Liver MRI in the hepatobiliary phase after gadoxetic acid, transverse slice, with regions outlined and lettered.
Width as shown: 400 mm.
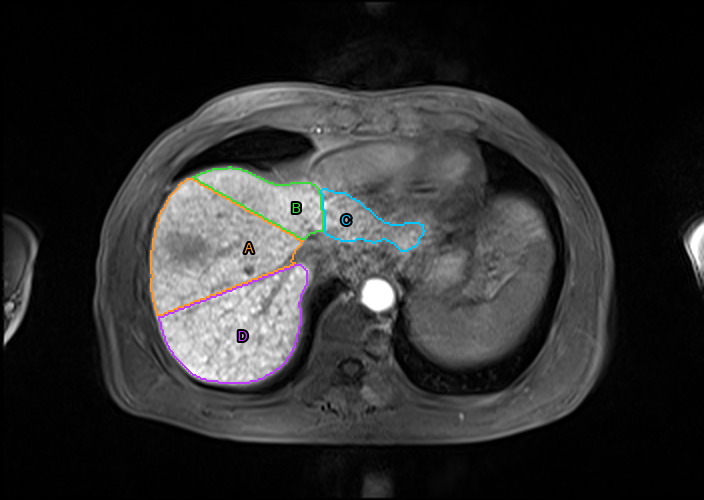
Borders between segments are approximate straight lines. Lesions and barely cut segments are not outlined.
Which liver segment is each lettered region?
A: segment 8
B: segment 4
C: segment 2
D: segment 7